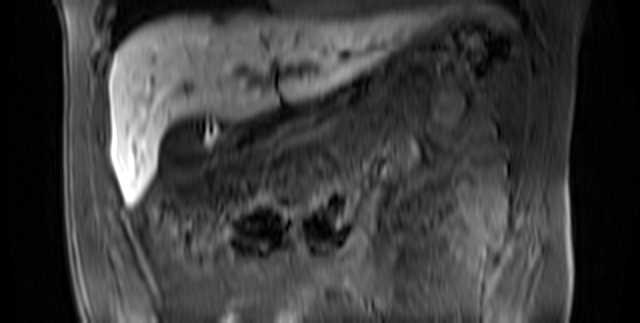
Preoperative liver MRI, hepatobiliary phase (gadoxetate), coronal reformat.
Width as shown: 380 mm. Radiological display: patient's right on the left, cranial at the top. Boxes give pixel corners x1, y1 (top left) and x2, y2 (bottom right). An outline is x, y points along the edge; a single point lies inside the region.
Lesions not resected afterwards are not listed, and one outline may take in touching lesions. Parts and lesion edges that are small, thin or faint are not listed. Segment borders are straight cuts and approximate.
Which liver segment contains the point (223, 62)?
Couinaud segment IV.
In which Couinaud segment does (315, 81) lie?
Couinaud segment III.
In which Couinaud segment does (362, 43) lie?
Couinaud segment II.
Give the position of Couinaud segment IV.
Outline 183,15 210,15 213,21 224,21 227,15 272,15 277,21 277,65 261,80 277,93 275,106 266,112 255,112 252,117 181,112 178,88 182,80.
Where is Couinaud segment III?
Outline 304,67 363,67 363,70 325,91 323,96 307,96 304,102 289,102 284,96 282,83 287,77 300,77.
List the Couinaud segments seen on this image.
Couinaud segments II, III, IV, V and VIII.